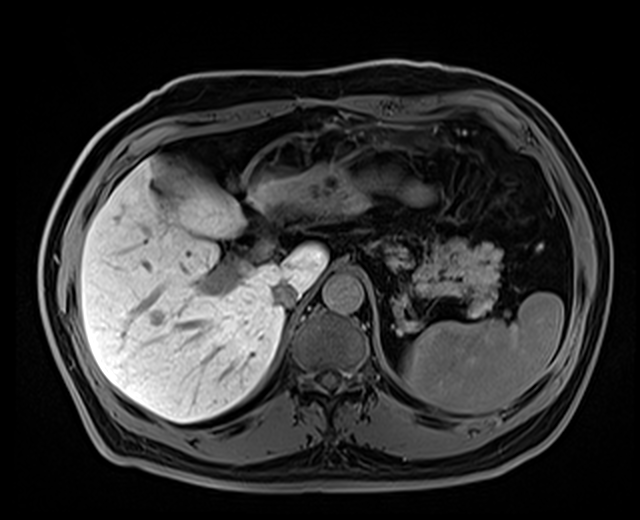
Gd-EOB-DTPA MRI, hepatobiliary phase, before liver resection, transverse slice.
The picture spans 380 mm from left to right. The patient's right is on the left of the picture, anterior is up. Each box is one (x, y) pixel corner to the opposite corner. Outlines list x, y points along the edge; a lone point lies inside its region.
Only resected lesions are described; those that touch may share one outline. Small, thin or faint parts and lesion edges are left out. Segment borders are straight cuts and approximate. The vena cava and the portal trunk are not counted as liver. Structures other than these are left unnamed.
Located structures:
- Liver: outline 146,160 168,174 209,186 239,206 243,225 237,233 209,240 219,255 199,280 204,294 225,296 264,264 279,264 306,244 317,244 327,254 323,271 301,297 287,283 271,288 283,323 273,357 257,383 227,409 195,421 168,419 110,381 84,325 86,236 112,192 and point (267, 195)
- Spleen: outline 540,294 555,296 561,304 559,337 545,369 513,399 489,409 454,409 428,399 412,385 408,362 422,334 444,322 481,326 499,320 509,328 522,304
- Liver lesion: outline 152,310 161,310 165,314 165,323 163,325 152,325 150,323 150,312; lying in segment VIII; 11 mm across on this slice; darker than the surrounding parenchyma